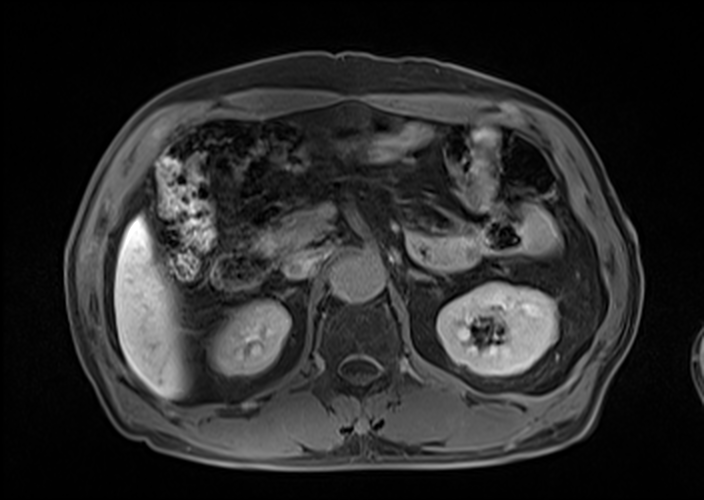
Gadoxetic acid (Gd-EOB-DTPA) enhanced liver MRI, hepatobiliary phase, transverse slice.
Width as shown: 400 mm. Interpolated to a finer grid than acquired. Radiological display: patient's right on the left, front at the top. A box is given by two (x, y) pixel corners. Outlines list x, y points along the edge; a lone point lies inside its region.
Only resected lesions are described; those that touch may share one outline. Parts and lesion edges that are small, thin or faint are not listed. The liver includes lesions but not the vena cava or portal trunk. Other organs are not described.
Located structures:
- Liver: (114, 220)-(185, 397)
- Right back muscle group (paraspinal): (198, 396)-(359, 457)
- Left back muscle group (paraspinal): (364, 392)-(525, 449)
No resected lesion lies on this slice.